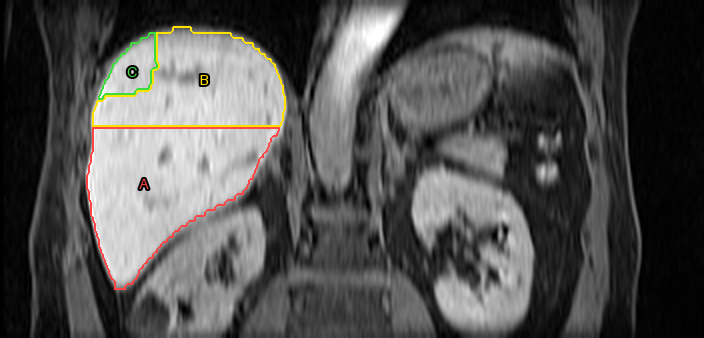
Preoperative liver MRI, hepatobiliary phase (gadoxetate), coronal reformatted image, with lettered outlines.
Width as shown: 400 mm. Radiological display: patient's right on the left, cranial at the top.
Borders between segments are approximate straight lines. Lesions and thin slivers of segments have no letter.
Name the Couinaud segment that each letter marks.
A: S6
B: S7
C: S8